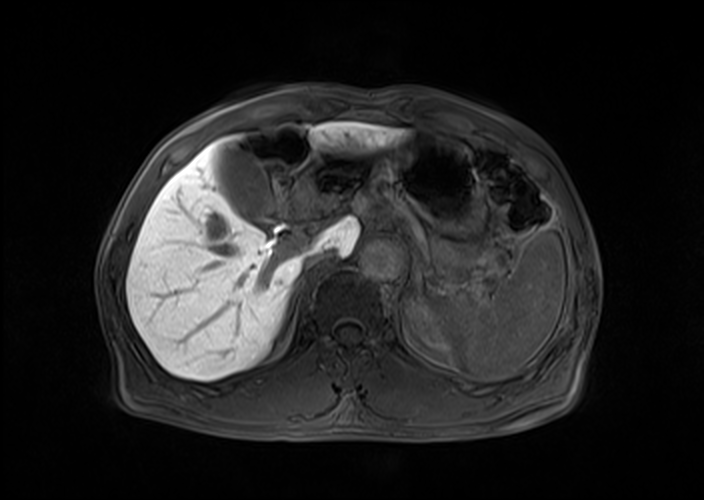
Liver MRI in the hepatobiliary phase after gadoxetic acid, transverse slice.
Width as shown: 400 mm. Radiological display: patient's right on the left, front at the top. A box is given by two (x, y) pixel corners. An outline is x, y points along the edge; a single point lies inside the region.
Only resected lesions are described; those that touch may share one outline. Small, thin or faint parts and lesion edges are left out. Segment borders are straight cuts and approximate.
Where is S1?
Outline (344, 216) (355, 216) (357, 218) (359, 235) (349, 255) (340, 257) (340, 250) (335, 247) (318, 247) (318, 238) (328, 226) (337, 224).
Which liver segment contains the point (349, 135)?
S3.
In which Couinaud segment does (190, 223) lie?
S5.
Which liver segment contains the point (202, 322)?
S7.
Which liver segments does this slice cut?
S1, S3, S4, S5 and S7.
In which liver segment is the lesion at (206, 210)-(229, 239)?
S5.
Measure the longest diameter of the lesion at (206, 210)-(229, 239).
About 18 mm.
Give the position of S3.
Outline (332, 120) (357, 120) (358, 122) (369, 122) (370, 124) (393, 126) (394, 128) (411, 128) (411, 137) (405, 141) (381, 149) (374, 149) (373, 151) (344, 151) (343, 149) (312, 147) (312, 144) (308, 141) (310, 126) (317, 126).